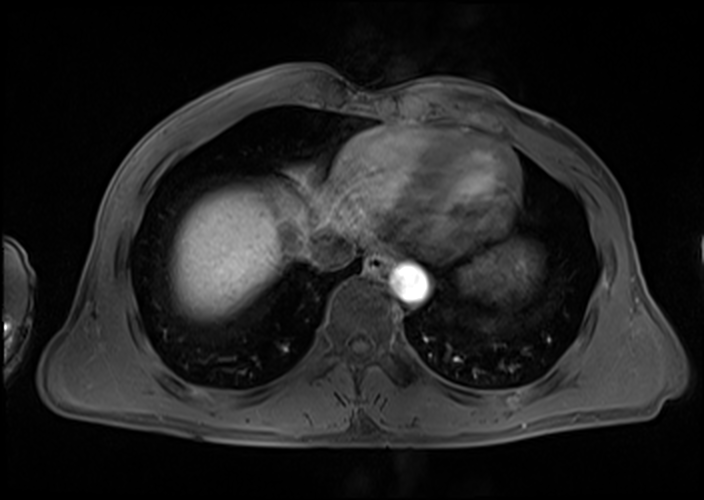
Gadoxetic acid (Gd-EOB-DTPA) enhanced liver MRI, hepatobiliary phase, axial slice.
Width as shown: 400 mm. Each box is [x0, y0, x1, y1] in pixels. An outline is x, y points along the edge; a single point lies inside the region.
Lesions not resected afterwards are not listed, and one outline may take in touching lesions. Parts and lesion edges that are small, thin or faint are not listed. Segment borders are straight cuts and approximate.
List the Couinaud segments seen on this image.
Segments IV, VII and VIII.
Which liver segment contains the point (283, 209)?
Segment IV (left medial section).